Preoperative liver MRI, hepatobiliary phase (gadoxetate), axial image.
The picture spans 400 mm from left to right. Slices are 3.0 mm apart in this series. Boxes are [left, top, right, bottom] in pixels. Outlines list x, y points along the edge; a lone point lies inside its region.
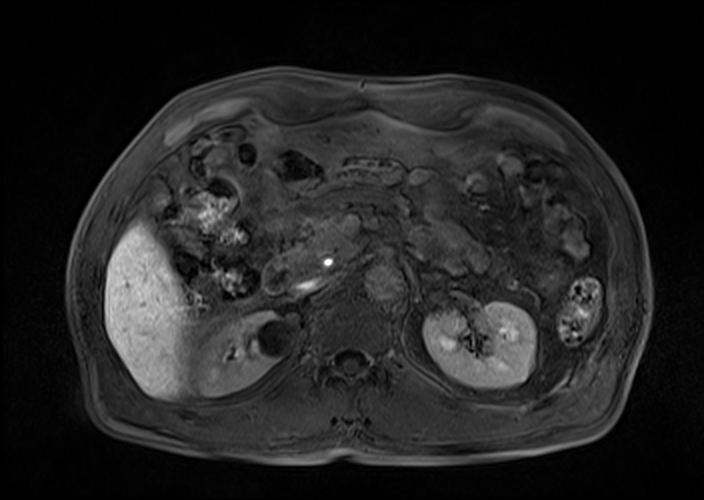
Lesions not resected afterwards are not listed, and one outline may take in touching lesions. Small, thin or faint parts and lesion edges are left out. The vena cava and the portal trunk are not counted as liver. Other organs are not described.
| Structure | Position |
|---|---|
| liver | outline 130,232 143,234 163,254 175,290 175,305 181,314 179,381 177,389 169,395 152,395 142,389 112,343 106,327 106,282 110,262 |
| right paraspinal muscle group (erector spinae) | (293, 413) |
| left paraspinal muscle group (erector spinae) | (407, 414) |
No lesion that was later resected is cut by this slice.